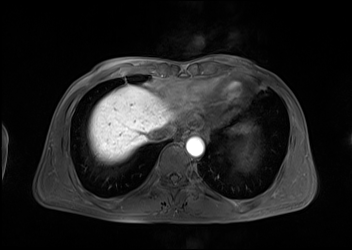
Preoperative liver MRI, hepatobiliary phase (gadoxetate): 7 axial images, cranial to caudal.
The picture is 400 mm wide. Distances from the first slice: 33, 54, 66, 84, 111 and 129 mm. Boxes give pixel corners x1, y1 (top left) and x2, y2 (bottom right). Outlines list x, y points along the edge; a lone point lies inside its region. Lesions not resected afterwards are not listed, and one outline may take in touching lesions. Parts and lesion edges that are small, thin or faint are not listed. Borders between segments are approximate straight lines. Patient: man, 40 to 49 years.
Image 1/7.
Shows Couinaud segments IV, VII and VIII.
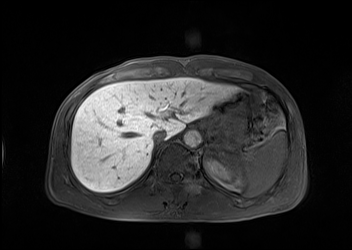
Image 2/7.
Shows Couinaud segments I, II, IV, VII and VIII.
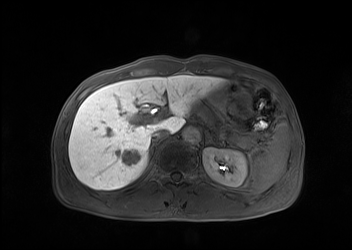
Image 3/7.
Shows Couinaud segments I, III, IV, VII and VIII. Liver lesion at x1=121 y1=149 x2=141 y2=166, in Couinaud segment VII, measuring 25 mm on this slice, hypointense to the surrounding liver.
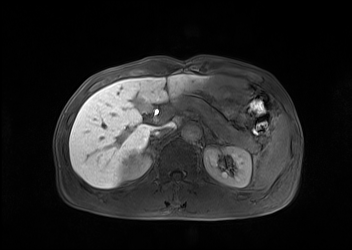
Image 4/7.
Shows Couinaud segments I, III, IV, V and VI. Liver lesion at x1=121 y1=153 x2=136 y2=164, in Couinaud segment VI, measuring 20 mm on this slice, hypointense relative to the liver.
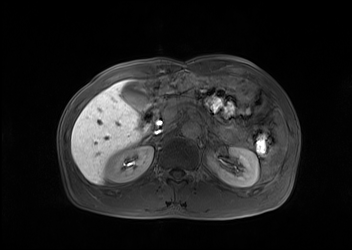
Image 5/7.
Shows Couinaud segments IV, V and VI.
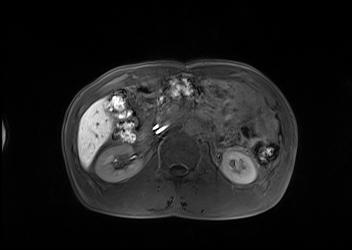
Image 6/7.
Shows the liver.
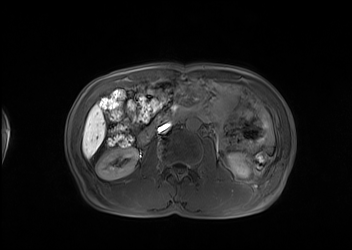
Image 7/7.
Shows the liver.
Summary: liver lesion in Couinaud segment VII with extension into Couinaud segment VI, up to 25 mm across; later resected. Pathology after resection: hepatocellular carcinoma. Non-tumoral liver on pathology: fibrosis or cirrhosis.